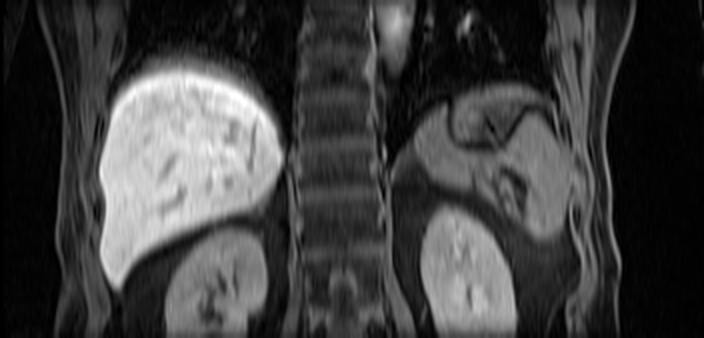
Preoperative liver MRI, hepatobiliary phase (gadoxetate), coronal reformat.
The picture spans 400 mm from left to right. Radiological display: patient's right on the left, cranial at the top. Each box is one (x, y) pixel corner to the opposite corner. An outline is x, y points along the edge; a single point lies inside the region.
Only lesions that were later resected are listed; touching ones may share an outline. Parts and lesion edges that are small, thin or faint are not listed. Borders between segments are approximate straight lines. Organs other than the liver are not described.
Segment VI is seen at (150, 197). Segment VII lies at (187, 107).